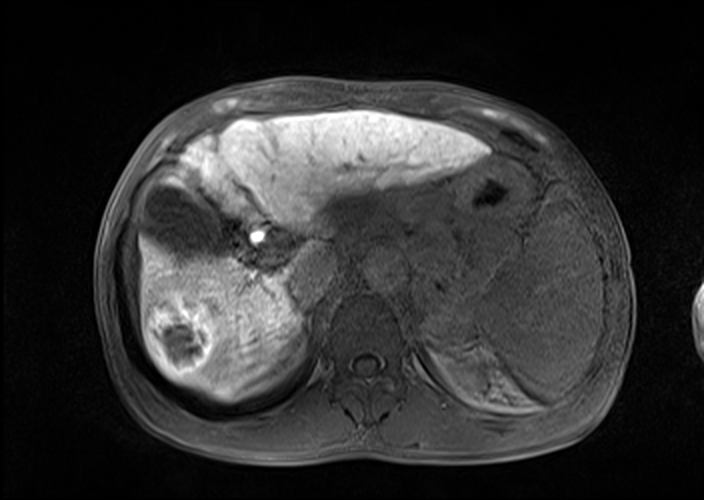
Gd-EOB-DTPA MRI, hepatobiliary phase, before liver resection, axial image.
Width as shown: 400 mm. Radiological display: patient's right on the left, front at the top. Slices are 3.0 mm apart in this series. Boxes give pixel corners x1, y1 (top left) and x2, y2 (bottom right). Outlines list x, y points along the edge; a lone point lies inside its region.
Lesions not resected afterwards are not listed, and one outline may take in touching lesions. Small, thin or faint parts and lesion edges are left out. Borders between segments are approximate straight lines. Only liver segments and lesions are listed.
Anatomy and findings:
- Couinaud segment III: (293, 164)
- Couinaud segment IV: (201, 164)
- Couinaud segment V: (171, 288)
- Couinaud segment VI: (239, 354)
- Lesion: x1=144 y1=290 x2=213 y2=377; in Couinaud segment VI with extension into Couinaud segment V; 52 mm across on this slice